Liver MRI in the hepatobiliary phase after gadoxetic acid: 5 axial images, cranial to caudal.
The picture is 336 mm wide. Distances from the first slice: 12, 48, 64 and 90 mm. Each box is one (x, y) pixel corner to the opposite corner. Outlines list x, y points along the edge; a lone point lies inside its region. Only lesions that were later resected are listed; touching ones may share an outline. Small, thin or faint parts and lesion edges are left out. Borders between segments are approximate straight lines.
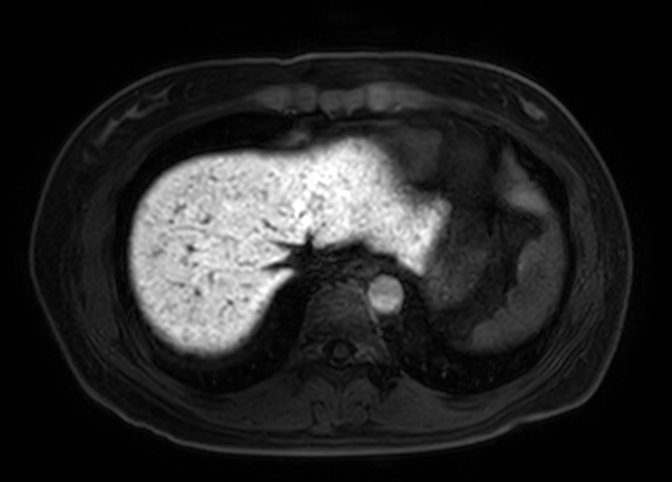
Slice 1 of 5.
Seen here: segments 2, 4, 7 and 8.
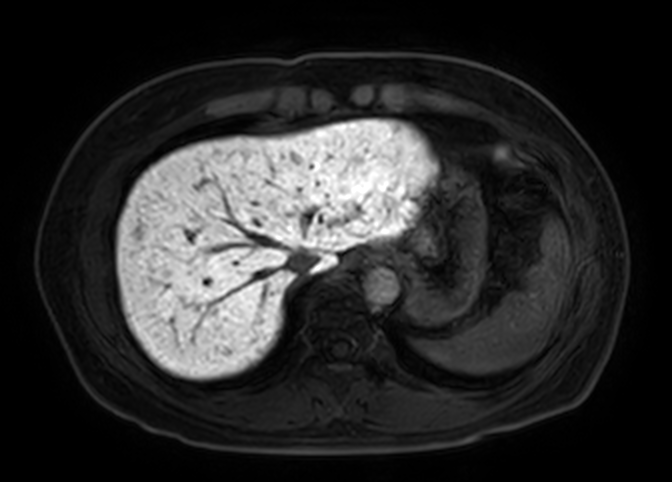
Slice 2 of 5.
Seen here: segments 1, 2, 4, 7 and 8.
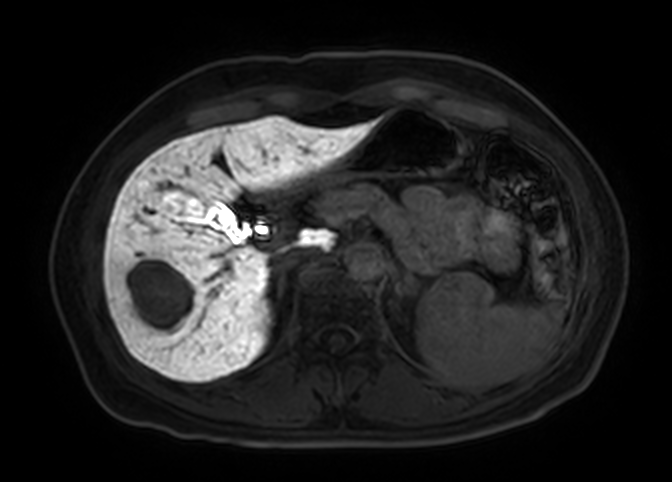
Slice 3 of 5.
Seen here: segments 1, 3, 4, 5 and 6. Focal liver lesion at (124, 258) to (195, 331), located in segment 6, partly also segment 5, longest diameter 41 mm here, hypointense to the surrounding liver.
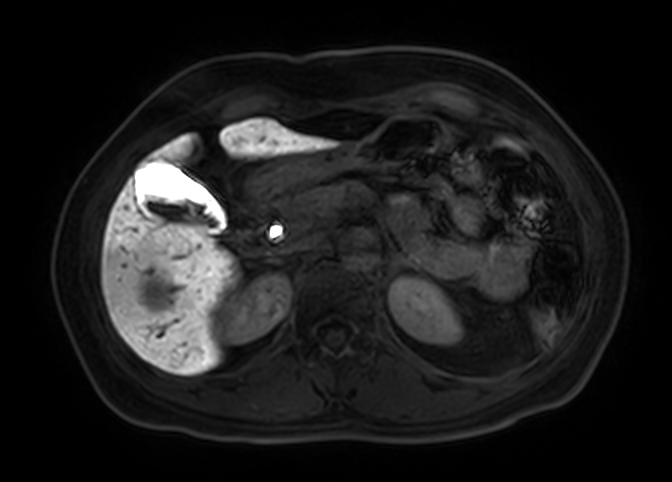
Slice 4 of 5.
Seen here: segments 3, 4, 5 and 6. Focal liver lesion at (138, 274) to (173, 309), lying in segment 6, measuring 19 mm on this slice, darker than the surrounding parenchyma.
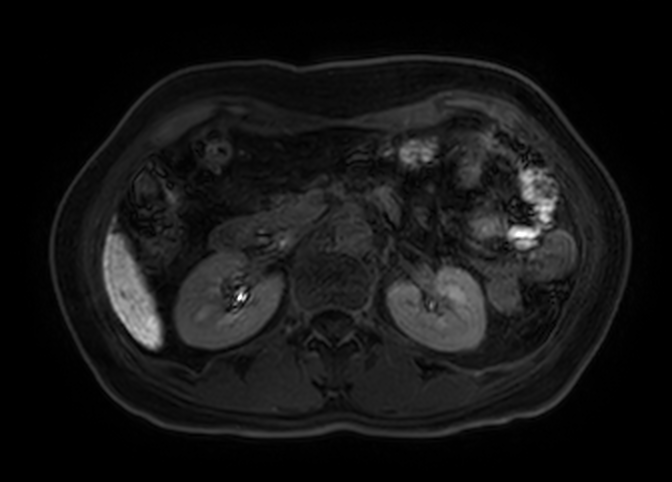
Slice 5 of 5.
Seen here: the liver.
Overall: focal liver lesion in segment 6 with extension into segment 5, up to 41 mm across; later resected. Pathology after resection: hepatocellular carcinoma. Non-tumoral liver on pathology: hepatitis.